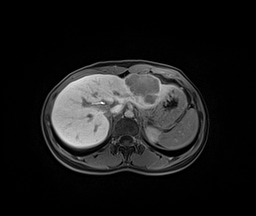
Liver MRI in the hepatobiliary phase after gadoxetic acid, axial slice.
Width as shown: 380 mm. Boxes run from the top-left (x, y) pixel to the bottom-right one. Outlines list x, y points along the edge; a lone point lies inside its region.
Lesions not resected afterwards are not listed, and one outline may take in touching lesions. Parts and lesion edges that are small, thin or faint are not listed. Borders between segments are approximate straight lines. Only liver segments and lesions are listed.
Segment I occupies (111, 104) to (122, 112). Segment II: (117, 73) to (170, 106). Segment IV: outline 95,74 114,75 120,79 116,92 116,99 112,101 108,101 101,99 98,96 84,78 86,76. Segment VII: (52, 115) to (108, 147). Segment VIII lies at outline 81,78 83,78 87,82 93,91 101,100 98,107 103,112 103,114 52,116 53,107 58,95 70,83. The hepatic lesion occupies (125, 74) to (160, 104), located in segment II, longest diameter 58 mm here, darker than the surrounding parenchyma.